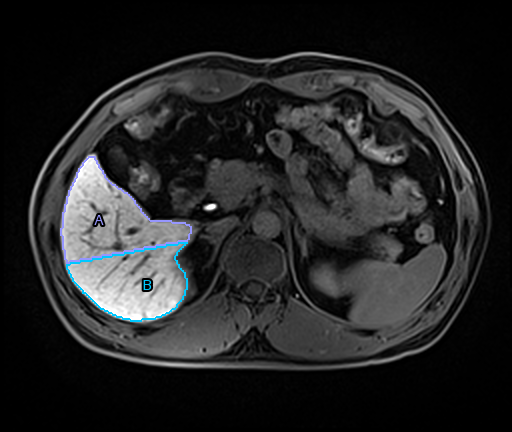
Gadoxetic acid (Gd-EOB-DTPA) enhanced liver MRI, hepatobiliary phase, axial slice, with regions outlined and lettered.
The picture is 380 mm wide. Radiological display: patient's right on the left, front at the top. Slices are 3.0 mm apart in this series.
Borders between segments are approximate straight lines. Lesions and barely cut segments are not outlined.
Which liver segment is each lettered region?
A: Couinaud segment V
B: Couinaud segment VI